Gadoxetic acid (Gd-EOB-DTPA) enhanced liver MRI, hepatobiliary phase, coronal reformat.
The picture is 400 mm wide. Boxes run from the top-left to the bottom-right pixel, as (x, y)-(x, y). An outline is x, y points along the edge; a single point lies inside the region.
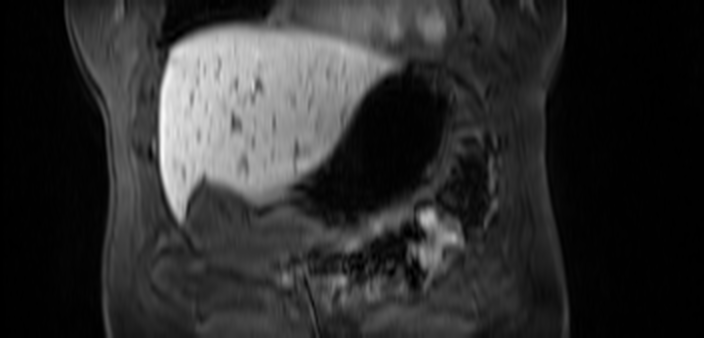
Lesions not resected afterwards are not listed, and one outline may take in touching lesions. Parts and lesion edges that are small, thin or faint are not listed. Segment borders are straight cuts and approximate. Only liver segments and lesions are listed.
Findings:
- Segment II: outline (292, 32) (328, 32) (331, 37) (344, 37) (347, 42) (360, 42) (363, 48) (392, 58) (393, 67) (390, 73) (381, 73) (369, 83) (362, 94) (263, 94) (270, 75) (284, 61)
- Segment III: outline (264, 95) (359, 95) (345, 122) (345, 130) (339, 133) (337, 141) (325, 154) (321, 167) (313, 168) (298, 184) (291, 184) (289, 194) (282, 200) (247, 200) (244, 194) (234, 194) (235, 190) (266, 188)
- Segment IV: outline (219, 26) (266, 26) (269, 32) (291, 32) (283, 61) (269, 75) (261, 91) (265, 107) (265, 184) (163, 184) (158, 167) (158, 112) (166, 59) (178, 51) (179, 42) (198, 37) (201, 32) (216, 32)
- Segment V: outline (164, 185) (193, 185) (185, 202) (185, 215) (179, 225) (164, 194)
This slice passes through no resected lesion.